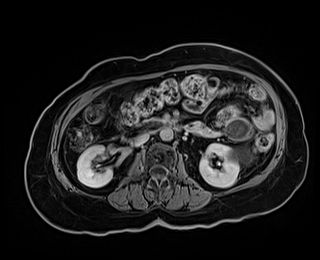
Gd-EOB-DTPA MRI, hepatobiliary phase, before liver resection, axial slice.
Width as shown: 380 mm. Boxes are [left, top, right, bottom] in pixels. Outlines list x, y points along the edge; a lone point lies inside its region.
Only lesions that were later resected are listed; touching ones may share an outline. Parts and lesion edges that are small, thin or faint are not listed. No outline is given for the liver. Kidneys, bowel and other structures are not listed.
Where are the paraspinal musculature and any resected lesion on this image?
The right paraspinal musculature lies at outline 133,184 141,185 143,189 148,184 150,185 153,198 147,203 147,207 145,209 135,208 130,202 128,203 129,209 121,209 115,207 109,202 109,194 124,189 126,187 129,188. Left paraspinal musculature: outline 167,185 169,185 172,188 175,186 185,186 189,190 202,191 210,193 212,195 207,203 193,210 190,210 187,204 183,204 178,209 168,209 166,204 162,200 162,193.